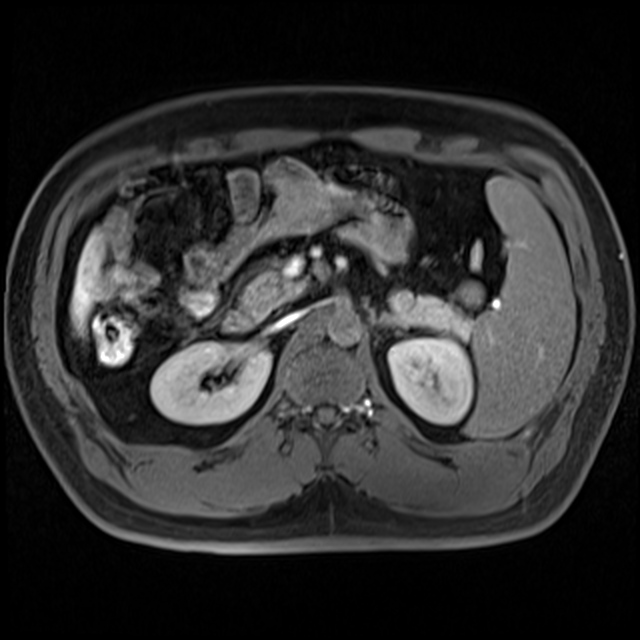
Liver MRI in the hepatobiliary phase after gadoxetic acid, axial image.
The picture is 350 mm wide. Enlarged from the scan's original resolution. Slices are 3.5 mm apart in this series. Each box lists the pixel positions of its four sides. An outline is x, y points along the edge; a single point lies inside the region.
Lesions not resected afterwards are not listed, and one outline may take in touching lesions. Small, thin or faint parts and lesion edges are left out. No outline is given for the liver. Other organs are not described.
The spleen lies at left=464, top=178, right=573, bottom=437. The right paraspinal muscle group occupies left=128, top=432, right=315, bottom=517. The left paraspinal muscle group is seen at left=336, top=436, right=533, bottom=517.